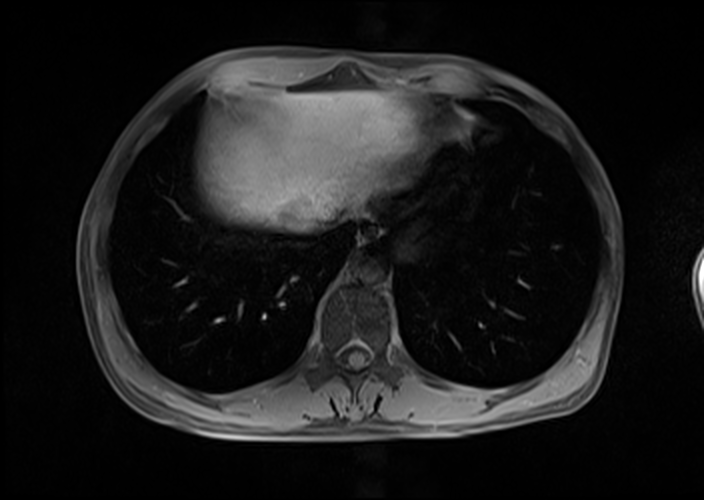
Hepatobiliary-phase MRI of the liver with Gd-EOB-DTPA, axial image.
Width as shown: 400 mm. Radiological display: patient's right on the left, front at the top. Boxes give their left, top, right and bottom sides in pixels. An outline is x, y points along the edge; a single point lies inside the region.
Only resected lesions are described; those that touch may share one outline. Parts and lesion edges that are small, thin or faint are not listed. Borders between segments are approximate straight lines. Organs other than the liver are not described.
{"segment II (left lateral section, superior)": "(345, 129)", "segment IV (left medial section)": "(283, 131)", "segment VIII (right anterior section, superior)": "(241, 179)"}